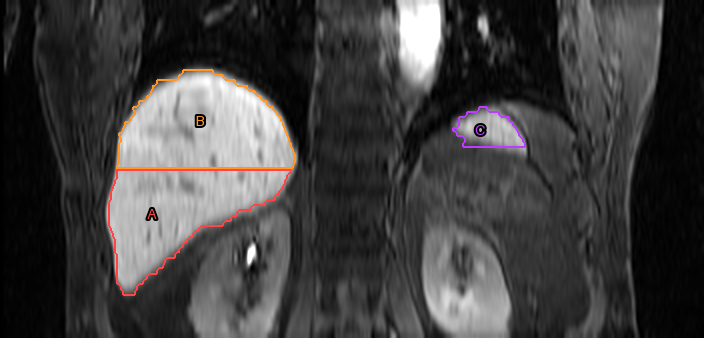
Hepatobiliary-phase MRI of the liver with Gd-EOB-DTPA, coronal reconstruction from the axial series, with regions outlined and lettered.
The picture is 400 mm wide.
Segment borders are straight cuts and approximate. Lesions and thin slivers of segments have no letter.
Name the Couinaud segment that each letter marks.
A: segment VI (right posterior section, inferior)
B: segment VII (right posterior section, superior)
C: segment II (left lateral section, superior)